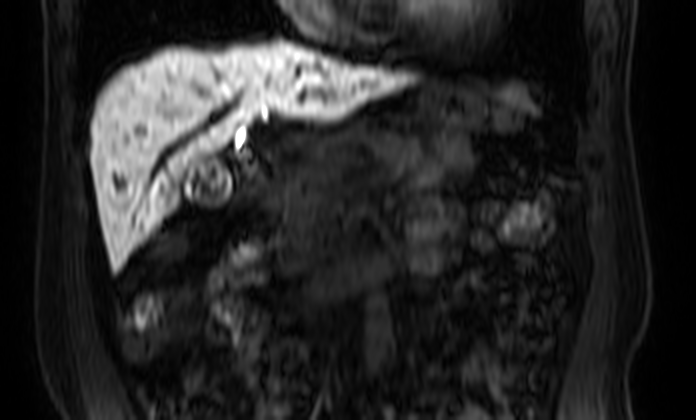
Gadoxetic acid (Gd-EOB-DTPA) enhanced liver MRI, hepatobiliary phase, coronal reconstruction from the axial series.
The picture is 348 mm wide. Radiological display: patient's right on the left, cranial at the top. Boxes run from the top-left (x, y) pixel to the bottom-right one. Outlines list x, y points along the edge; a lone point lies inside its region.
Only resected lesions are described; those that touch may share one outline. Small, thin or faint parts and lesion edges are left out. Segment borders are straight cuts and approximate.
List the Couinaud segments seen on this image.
Segments II, IV, V and VIII.
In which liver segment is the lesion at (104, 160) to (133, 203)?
Segment V.
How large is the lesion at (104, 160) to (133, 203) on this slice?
About 23 mm.
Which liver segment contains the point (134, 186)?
Segment V (right anterior section, inferior).
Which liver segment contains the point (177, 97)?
Segment VIII (right anterior section, superior).
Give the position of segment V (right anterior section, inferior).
Outline 96,148 217,148 211,153 214,159 191,159 181,165 183,178 171,181 181,202 161,213 167,222 137,243 118,271 110,266 96,210 100,205 92,178 94,165 88,158.
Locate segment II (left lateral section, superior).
Outline 272,40 304,44 313,49 313,56 334,56 331,64 386,64 389,68 408,68 419,78 390,95 377,95 364,107 355,107 356,115 277,115 268,102 272,94.